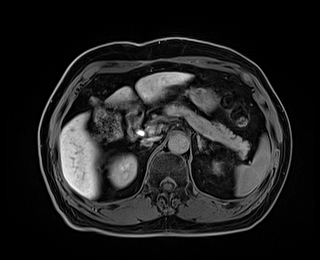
Liver MRI in the hepatobiliary phase after gadoxetic acid, axial slice.
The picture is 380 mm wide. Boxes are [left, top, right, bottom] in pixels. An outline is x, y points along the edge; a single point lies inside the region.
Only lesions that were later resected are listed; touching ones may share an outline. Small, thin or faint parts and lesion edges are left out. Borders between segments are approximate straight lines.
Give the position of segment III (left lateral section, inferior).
[136, 72, 191, 100].
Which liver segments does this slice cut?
Segments III, IV, V and VI.
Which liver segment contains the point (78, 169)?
Segment VI (right posterior section, inferior).
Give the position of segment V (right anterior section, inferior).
[60, 114, 95, 155].